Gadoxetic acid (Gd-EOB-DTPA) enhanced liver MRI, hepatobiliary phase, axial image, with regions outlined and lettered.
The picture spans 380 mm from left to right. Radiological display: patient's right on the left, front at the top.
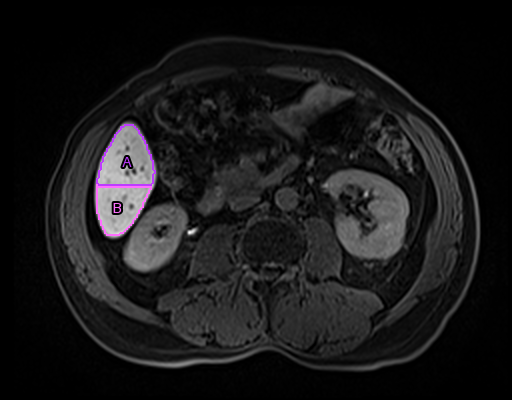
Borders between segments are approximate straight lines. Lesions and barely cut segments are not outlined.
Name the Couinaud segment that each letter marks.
A: S5
B: S6